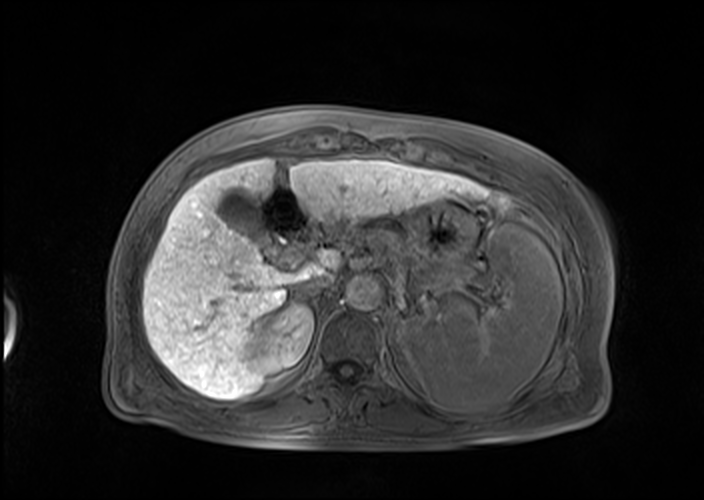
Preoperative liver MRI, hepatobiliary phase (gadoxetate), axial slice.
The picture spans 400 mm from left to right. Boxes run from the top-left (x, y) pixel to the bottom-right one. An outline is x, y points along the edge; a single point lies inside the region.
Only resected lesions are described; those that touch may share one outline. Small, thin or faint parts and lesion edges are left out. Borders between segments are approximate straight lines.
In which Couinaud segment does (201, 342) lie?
Couinaud segment VI.
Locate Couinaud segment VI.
Outline 276,284 283,284 285,299 277,307 262,313 247,328 241,346 243,365 261,378 255,391 243,397 224,399 196,391 160,359 148,341 144,316 140,315 144,310.
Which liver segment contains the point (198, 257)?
Couinaud segment V.
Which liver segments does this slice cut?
Couinaud segments I, III, IV, V and VI.